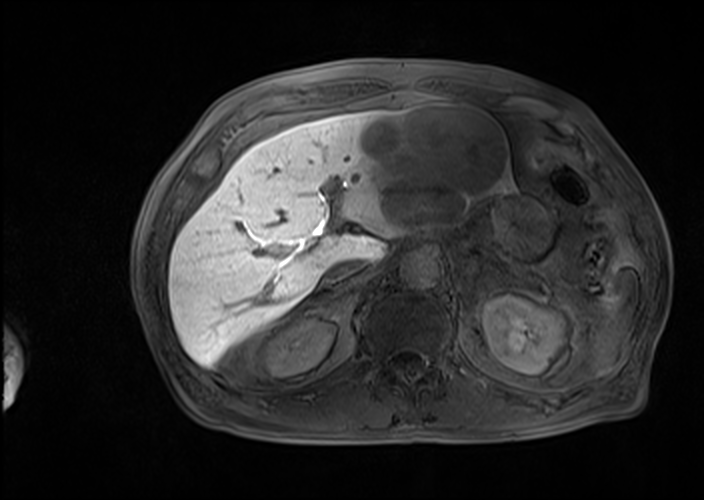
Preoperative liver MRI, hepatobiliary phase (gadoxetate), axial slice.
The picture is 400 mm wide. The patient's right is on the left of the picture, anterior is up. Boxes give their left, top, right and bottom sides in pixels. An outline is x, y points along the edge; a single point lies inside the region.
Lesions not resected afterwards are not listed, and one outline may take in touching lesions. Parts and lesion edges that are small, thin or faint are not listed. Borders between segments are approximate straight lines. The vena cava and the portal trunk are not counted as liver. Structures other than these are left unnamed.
Liver: outline (438, 102) (471, 104) (487, 110) (499, 122) (509, 140) (515, 193) (482, 199) (459, 223) (435, 233) (380, 237) (385, 251) (379, 259) (344, 259) (328, 267) (289, 311) (244, 333) (207, 363) (182, 345) (172, 325) (168, 301) (172, 248) (188, 220) (256, 144) (286, 130) (344, 114) (407, 110). The right back muscle group (paraspinal) is seen at (348, 404). The left back muscle group (paraspinal) lies at (461, 407). The liver lesion is seen at outline (424, 104) (457, 106) (487, 116) (509, 142) (507, 175) (491, 191) (472, 201) (459, 223) (437, 231) (396, 231) (386, 223) (376, 203) (374, 168) (378, 162) (370, 161) (360, 153) (358, 134) (366, 122) (382, 114) (411, 112), in S2, measuring 86 mm on this slice, darker than the surrounding parenchyma.